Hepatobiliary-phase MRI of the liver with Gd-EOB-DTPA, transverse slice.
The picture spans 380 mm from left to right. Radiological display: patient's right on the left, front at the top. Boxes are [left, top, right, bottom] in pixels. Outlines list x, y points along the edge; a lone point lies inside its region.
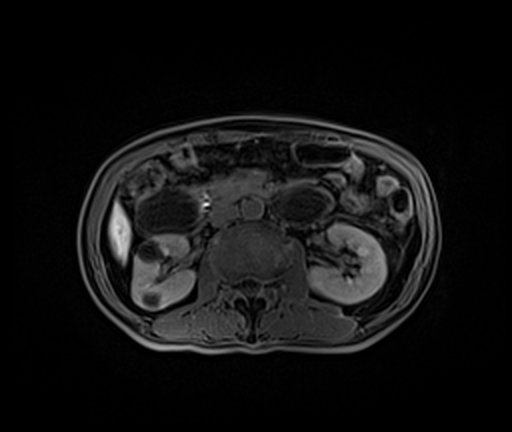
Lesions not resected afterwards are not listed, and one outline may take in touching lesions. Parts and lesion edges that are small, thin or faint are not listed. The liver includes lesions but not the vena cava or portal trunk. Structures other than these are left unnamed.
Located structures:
- Liver: [108, 198, 131, 265]
- Right paraspinal muscle group (erector spinae): [152, 298, 245, 339]
- Left paraspinal muscle group (erector spinae): [260, 298, 355, 339]